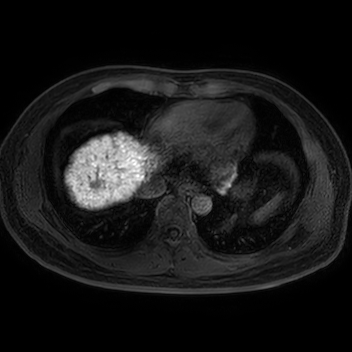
Gd-EOB-DTPA MRI, hepatobiliary phase, before liver resection: 7 axial slices through the liver, ordered from head to feet.
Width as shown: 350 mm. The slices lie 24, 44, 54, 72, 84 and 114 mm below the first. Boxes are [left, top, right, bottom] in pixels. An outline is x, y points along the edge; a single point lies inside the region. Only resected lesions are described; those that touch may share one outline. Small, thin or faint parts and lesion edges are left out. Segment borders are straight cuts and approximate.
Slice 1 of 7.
Cuts segments IV and VIII.
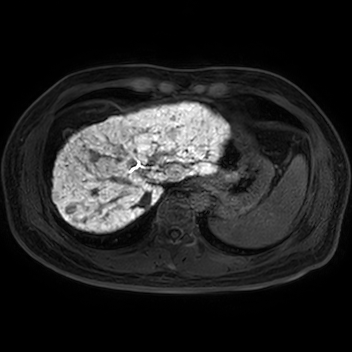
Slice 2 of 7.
Cuts segments I, II, IV, VII and VIII.
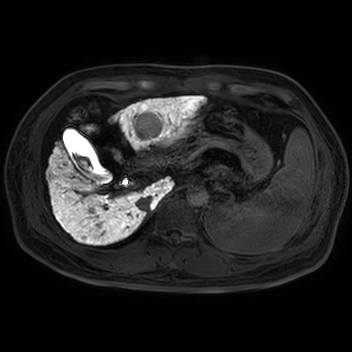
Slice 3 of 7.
Cuts segments I, III, V and VI. Focal liver lesion at [134, 112, 162, 140], in segment III, longest diameter 30 mm here, hypointense relative to the liver.
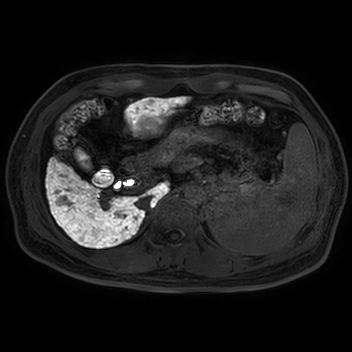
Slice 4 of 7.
Cuts segments I, III, V and VI. Focal liver lesion at [136, 114, 157, 137], located in segment III, measuring 24 mm on this slice, darker than the surrounding parenchyma.
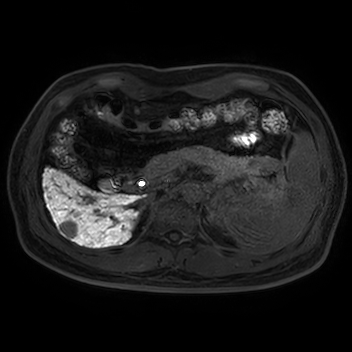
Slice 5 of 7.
Cuts segments V and VI.
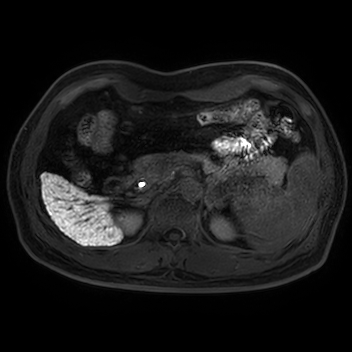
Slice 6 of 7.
Cuts segments V and VI.
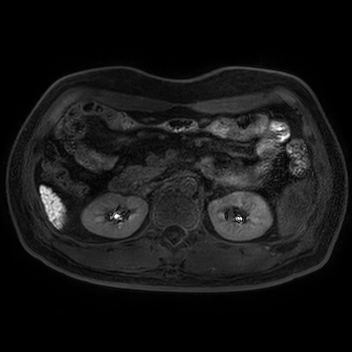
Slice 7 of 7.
Cuts the liver.
Overall: focal liver lesion in segment III, up to 30 mm across; later resected. Pathology after resection: high-grade dysplastic nodules. Non-tumoral liver on pathology: fibrosis or cirrhosis.